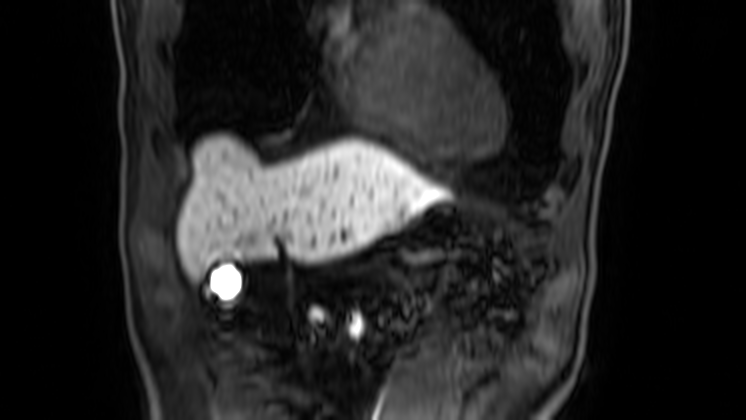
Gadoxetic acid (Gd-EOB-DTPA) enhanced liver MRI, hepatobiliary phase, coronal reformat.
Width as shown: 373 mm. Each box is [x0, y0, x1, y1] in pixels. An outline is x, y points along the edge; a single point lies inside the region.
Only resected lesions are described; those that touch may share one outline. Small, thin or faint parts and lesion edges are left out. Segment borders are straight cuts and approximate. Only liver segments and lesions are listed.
On this slice:
- Segment II (left lateral section, superior): outline 351,136 386,144 391,152 405,157 399,161 401,164 414,164 417,172 445,182 441,187 298,187 298,165 307,152 316,152 319,144 348,140
- Segment III (left lateral section, inferior): outline 298,188 444,188 457,198 429,207 400,231 387,231 356,251 335,255 326,263 301,263 288,258 288,249 278,239 298,206
- Segment IV (left medial section): outline 203,136 240,136 263,168 301,160 299,198 275,241 274,259 211,259 205,278 187,283 178,258 180,229 192,186 188,177 196,174 190,157 198,145 192,141